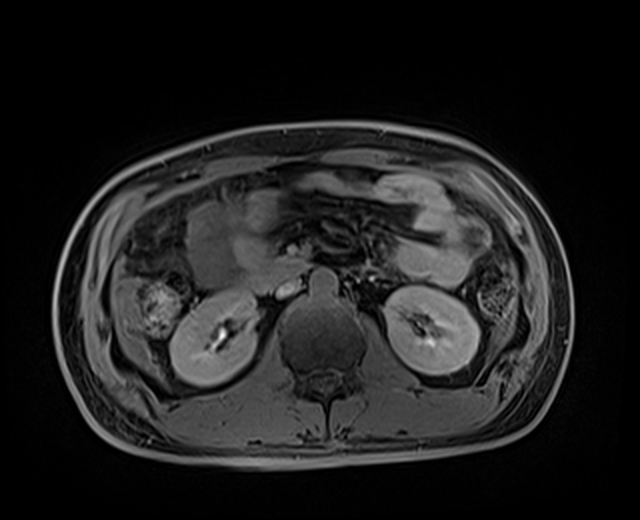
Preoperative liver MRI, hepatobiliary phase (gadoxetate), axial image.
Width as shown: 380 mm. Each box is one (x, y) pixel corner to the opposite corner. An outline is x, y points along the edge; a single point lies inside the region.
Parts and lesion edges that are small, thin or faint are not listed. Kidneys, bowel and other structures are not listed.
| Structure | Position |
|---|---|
| right paraspinal muscle group (erector spinae) | outline 274,396 287,396 302,406 317,406 321,437 306,429 297,434 301,443 250,439 243,447 230,447 188,443 168,429 168,416 192,402 269,400 |
| left paraspinal muscle group (erector spinae) | outline 370,390 397,390 414,396 479,394 491,400 495,415 479,427 459,433 429,437 354,435 348,439 350,430 347,427 334,427 334,408 342,402 357,400 |